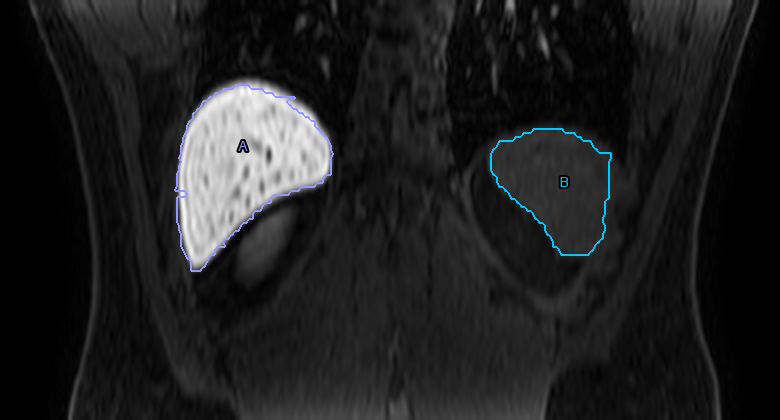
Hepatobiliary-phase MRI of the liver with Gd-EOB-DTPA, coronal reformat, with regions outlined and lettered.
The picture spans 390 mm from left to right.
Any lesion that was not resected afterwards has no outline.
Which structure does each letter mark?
A: liver
B: spleen